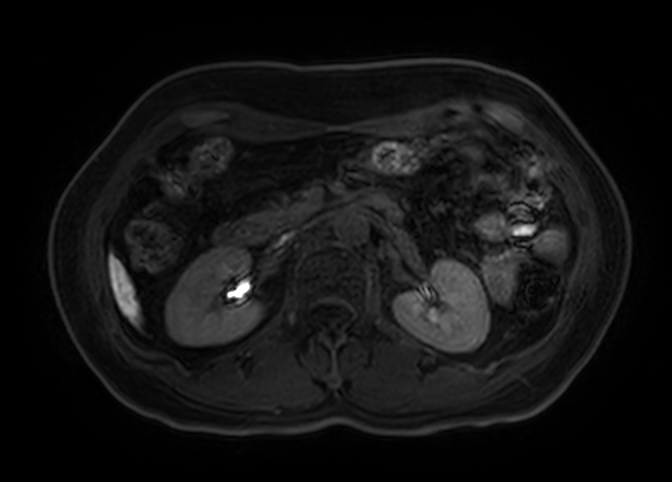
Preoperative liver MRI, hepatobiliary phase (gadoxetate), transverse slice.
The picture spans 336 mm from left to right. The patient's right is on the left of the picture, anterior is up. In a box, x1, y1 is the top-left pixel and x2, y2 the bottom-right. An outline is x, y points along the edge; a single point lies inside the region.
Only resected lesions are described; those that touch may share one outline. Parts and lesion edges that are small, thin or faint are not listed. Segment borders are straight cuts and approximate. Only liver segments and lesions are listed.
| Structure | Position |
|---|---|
| segment VI | outline 124,284 129,284 133,290 133,299 137,304 137,315 135,319 130,319 122,311 118,303 118,298 116,297 116,292 114,291 114,286 123,286 |
This slice passes through no resected lesion.